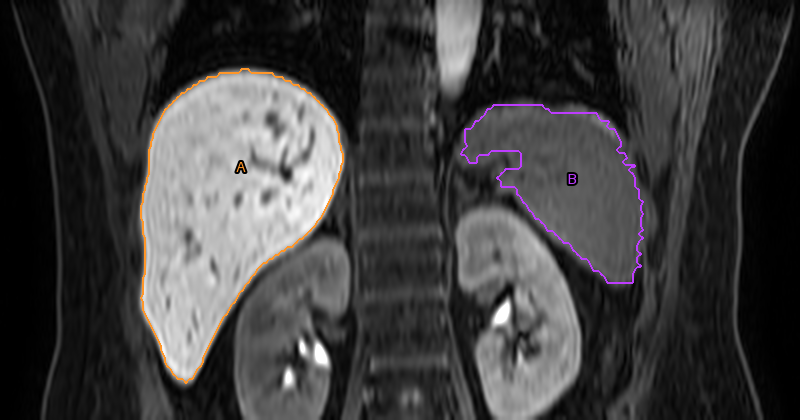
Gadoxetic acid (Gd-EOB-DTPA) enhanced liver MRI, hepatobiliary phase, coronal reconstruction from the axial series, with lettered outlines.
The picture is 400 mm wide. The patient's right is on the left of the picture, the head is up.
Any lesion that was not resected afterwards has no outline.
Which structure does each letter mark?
A: liver
B: spleen